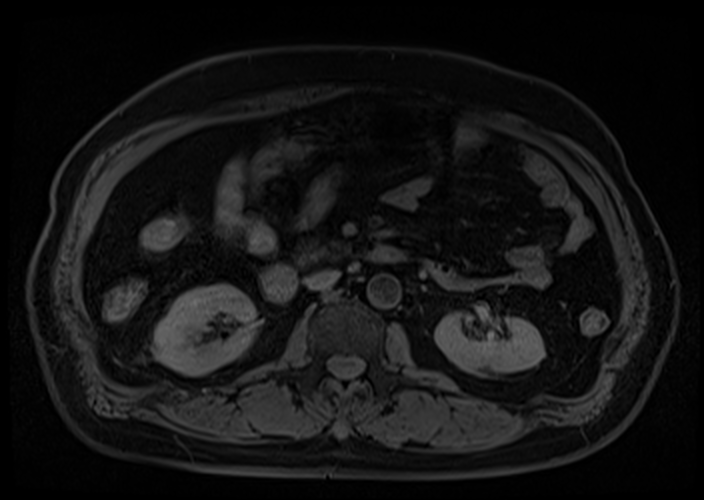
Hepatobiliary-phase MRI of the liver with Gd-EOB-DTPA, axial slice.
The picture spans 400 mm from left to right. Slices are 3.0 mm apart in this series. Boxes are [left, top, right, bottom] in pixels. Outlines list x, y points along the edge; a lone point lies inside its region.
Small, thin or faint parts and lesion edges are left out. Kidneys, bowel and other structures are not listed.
On this slice:
- Right paraspinal muscle group: [166, 384, 331, 439]
- Left paraspinal muscle group: [352, 394, 519, 449]